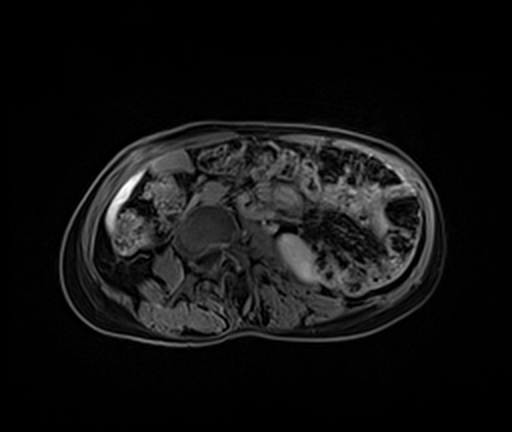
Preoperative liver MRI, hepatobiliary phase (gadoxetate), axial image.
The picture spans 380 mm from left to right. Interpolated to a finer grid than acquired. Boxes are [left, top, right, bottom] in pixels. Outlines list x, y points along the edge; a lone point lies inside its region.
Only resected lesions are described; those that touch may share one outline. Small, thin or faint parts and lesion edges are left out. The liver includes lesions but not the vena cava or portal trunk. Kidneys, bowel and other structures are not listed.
{"liver": "outline 136,176 137,176 137,181 133,184 133,187 131,188 129,195 117,206 113,219 111,221 108,221 108,210 110,209 110,206 112,205 114,198 118,195 118,192 124,187 124,184 128,180 131,180 132,178 135,178", "right paraspinal musculature": "outline 202,294 223,304 219,317 225,320 225,325 219,333 192,329 166,335 146,327 138,315 138,306 142,302 161,304 164,308 175,308 185,302 188,308 195,304 205,310 198,301", "left paraspinal musculature": "outline 254,264 320,296 343,298 345,309 333,319 306,325 312,313 308,309 293,329 268,331 264,326 272,319 272,312 261,295 263,321 256,315"}